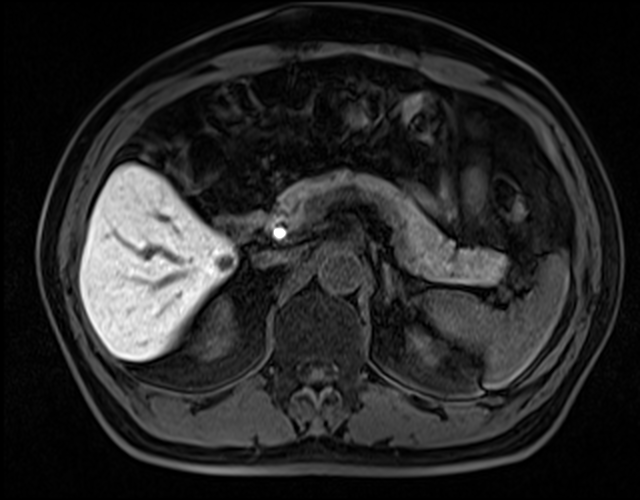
Preoperative liver MRI, hepatobiliary phase (gadoxetate), axial image.
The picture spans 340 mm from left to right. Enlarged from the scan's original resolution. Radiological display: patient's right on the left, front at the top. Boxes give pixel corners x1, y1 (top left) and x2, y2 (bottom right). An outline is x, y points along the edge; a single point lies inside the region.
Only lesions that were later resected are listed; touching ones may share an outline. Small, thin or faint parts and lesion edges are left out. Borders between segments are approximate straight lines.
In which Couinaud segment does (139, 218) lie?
Segment V.
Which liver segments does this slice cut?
Segments V and VI.
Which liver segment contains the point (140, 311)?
Segment VI.
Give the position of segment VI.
x1=80 y1=264 x2=237 y2=363.